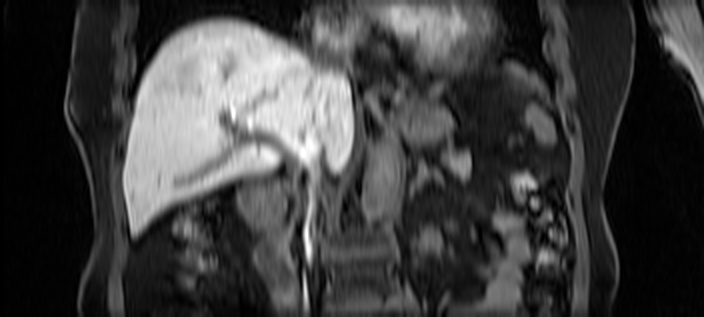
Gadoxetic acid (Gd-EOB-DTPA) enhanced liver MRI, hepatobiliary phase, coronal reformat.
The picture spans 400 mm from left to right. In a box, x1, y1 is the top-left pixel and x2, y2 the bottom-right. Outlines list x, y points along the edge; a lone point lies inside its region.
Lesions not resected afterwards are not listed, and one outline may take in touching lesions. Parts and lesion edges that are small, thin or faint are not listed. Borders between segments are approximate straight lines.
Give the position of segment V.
x1=122 y1=127 x2=279 y2=231 and x1=262 y1=127 x2=293 y2=147.
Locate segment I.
Outline 327,69 345,75 351,96 353,141 342,168 329,168 320,157 302,157 292,141 314,74 324,74.
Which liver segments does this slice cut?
Segments I, V and VIII.
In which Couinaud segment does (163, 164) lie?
Segment V.